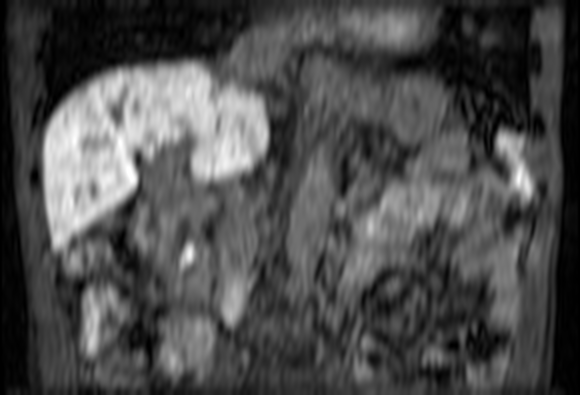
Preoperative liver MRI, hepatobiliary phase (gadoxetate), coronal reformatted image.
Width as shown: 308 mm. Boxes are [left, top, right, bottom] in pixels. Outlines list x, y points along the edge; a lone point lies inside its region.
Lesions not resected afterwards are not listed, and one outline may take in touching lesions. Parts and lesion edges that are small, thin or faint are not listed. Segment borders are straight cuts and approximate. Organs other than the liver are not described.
Segment I: (235, 136). Segment V lies at (74, 194). Segment VIII is seen at (136, 108). The liver lesion is seen at [248, 138, 265, 164], located in segment I, 15 mm across on this slice.